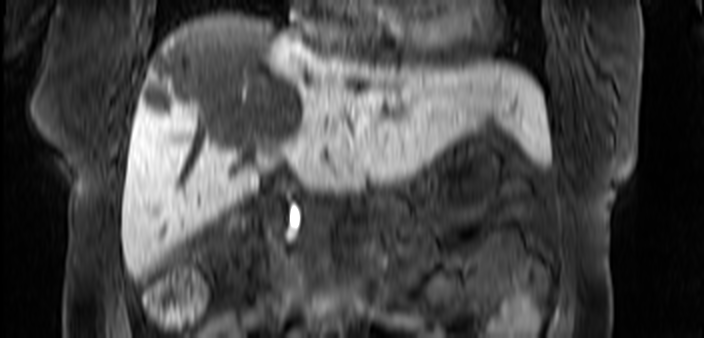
Hepatobiliary-phase MRI of the liver with Gd-EOB-DTPA, coronal reformat.
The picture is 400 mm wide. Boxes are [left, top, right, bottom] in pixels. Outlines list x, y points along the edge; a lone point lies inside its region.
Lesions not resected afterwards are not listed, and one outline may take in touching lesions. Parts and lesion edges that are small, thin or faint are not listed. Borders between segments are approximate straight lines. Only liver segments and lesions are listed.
Findings:
- S1: outline 325,106 338,106 349,117 357,162 365,175 363,194 308,194 308,186 288,162 292,143 300,141 300,132 308,117
- S2: outline 469,63 512,63 515,69 522,69 534,79 545,96 551,133 549,141 519,142 500,120 483,120 480,126 465,131 456,142 354,141 348,115 349,69 466,69
- S3: outline 356,143 453,143 453,146 437,152 412,179 402,179 400,184 373,184 362,172 and outline 517,142 550,142 553,154 551,162 546,168 539,168 524,147 516,146
- S4: outline 305,42 309,48 315,48 311,54 313,58 346,58 353,67 347,70 347,115 338,105 325,105 322,110 315,110 307,117 300,131 302,122 298,91 302,88 302,54
- S5: outline 209,142 287,143 287,146 283,157 277,157 259,175 249,194 233,200 205,221 204,207 210,199 206,180 212,180 220,172 220,165 228,162 226,154 216,147 209,147
- S6: outline 127,142 207,143 209,148 224,153 227,159 219,165 219,172 212,179 205,180 209,199 203,207 201,225 166,258 147,268 146,279 133,279 124,257 120,202
- S7: outline 185,21 199,37 206,37 213,43 221,54 221,61 227,64 229,72 223,80 225,109 215,122 215,130 208,142 129,142 136,96 144,83 148,64
- S8: outline 197,16 252,16 255,21 272,21 279,37 298,37 303,43 303,72 297,91 301,125 292,142 210,141 226,109 224,80 230,70 214,43 188,25
- Lesion: [138, 16, 299, 157]; located in S7 and S8; measuring 93 mm on this slice; hypointense relative to the liver